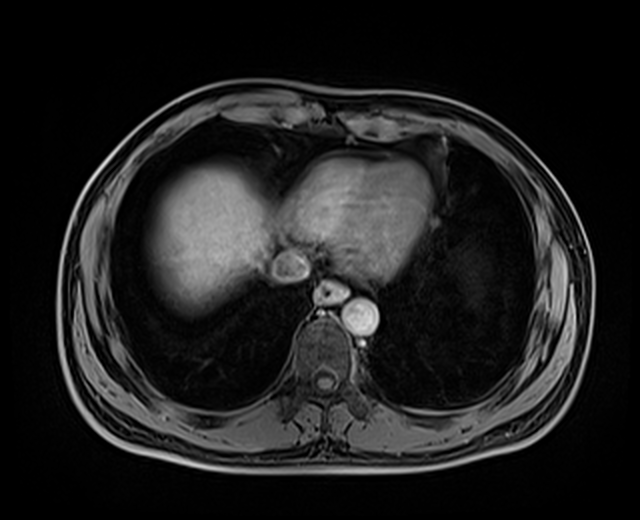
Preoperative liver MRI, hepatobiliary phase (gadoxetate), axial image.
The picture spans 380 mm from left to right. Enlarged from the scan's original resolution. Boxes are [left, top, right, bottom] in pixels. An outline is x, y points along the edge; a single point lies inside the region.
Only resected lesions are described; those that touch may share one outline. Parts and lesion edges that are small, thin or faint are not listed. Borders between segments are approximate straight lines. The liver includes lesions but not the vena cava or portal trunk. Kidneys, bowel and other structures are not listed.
The liver lies at outline 202,168 227,170 245,184 263,208 265,239 257,248 255,261 239,277 214,289 207,301 188,305 166,285 156,261 154,242 164,198 188,174.